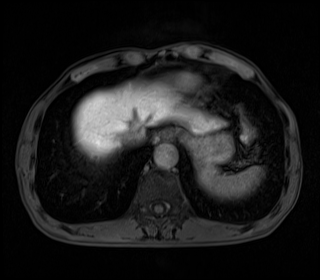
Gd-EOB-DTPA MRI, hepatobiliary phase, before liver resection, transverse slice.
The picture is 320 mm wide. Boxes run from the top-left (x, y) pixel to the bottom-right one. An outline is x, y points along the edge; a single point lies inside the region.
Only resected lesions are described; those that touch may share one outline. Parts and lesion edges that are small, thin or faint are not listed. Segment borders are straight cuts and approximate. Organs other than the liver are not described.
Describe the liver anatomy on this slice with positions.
Segment II (left lateral section, superior) is seen at outline 154,83 160,83 171,89 185,103 221,119 227,123 227,125 208,132 198,133 188,125 177,120 169,120 154,125 140,123 138,121 136,90. Segment IV (left medial section) lies at outline 125,88 131,88 136,91 137,122 127,124 84,102 94,94 113,92. Segment VII (right posterior section, superior) occupies outline 112,140 116,141 116,145 107,152 102,154 93,154 84,147 85,146. Segment VIII (right anterior section, superior): outline 83,103 120,120 128,127 115,139 82,145 78,140 76,132 76,115.